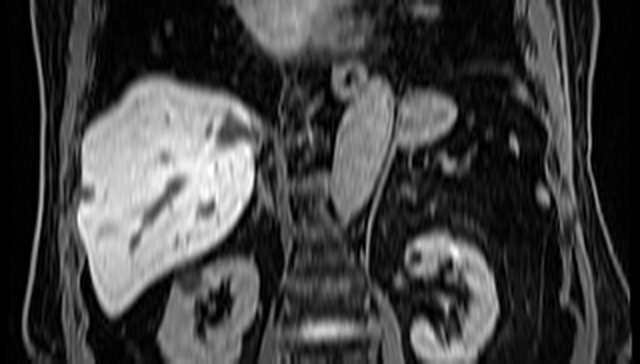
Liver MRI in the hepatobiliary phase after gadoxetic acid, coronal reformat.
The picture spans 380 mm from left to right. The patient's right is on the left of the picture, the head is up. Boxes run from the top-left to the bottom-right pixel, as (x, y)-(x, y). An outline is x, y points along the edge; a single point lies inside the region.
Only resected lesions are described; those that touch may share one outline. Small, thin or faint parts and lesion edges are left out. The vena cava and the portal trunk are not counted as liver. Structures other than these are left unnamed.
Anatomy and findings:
- Liver: (78, 76)-(253, 317)
This slice passes through no resected lesion.